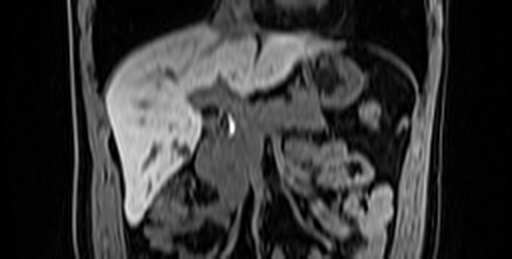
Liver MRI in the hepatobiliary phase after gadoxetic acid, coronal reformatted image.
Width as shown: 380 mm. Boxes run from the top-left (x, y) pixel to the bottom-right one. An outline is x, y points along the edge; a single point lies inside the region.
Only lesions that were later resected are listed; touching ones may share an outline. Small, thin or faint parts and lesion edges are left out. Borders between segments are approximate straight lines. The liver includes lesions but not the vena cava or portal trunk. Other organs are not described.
{"liver": "outline 191,24 206,24 228,40 252,32 258,52 269,36 279,32 318,36 334,40 339,47 298,56 280,80 246,96 235,92 222,76 210,88 189,92 185,99 201,118 199,136 189,156 155,191 139,221 131,222 126,213 124,167 106,104 112,78 134,49", "hepatic lesion": "(176, 142) to (189, 157); in segment 5; 13 mm across on this slice; hypointense to the surrounding liver"}